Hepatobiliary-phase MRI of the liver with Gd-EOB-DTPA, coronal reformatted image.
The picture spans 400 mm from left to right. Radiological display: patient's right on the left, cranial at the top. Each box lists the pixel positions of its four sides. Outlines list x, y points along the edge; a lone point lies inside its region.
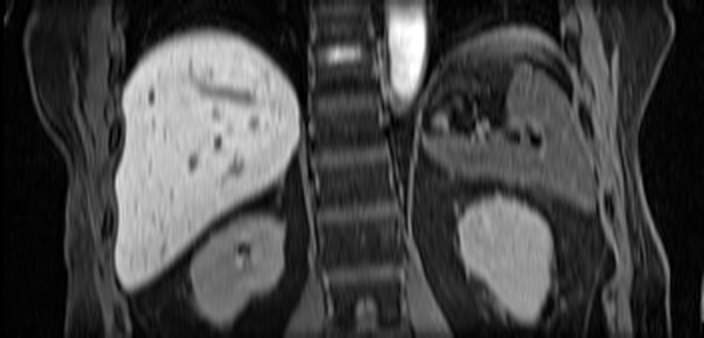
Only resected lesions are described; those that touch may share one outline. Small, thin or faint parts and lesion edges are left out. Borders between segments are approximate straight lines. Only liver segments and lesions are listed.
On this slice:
- Segment VI (right posterior section, inferior): outline (125, 142) (297, 143) (297, 146) (276, 184) (269, 184) (261, 194) (253, 194) (250, 200) (223, 210) (143, 289) (122, 289) (116, 278) (114, 249) (118, 230) (116, 170)
- Segment VII (right posterior section, superior): outline (189, 32) (226, 32) (269, 59) (289, 80) (297, 101) (297, 142) (126, 141) (124, 116) (152, 114) (140, 109) (146, 104) (144, 99) (124, 99) (128, 80) (154, 48)
- Segment VIII (right anterior section, superior): outline (123, 100) (144, 100) (145, 104) (141, 105) (139, 107) (139, 109) (141, 111) (150, 111) (151, 114) (150, 115) (124, 115) (124, 107) (122, 104)